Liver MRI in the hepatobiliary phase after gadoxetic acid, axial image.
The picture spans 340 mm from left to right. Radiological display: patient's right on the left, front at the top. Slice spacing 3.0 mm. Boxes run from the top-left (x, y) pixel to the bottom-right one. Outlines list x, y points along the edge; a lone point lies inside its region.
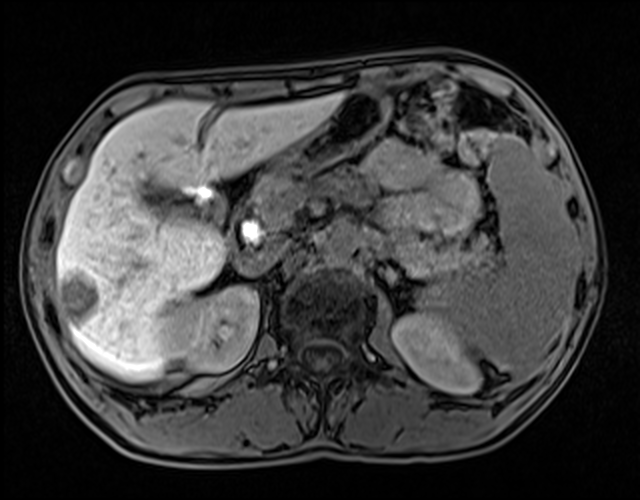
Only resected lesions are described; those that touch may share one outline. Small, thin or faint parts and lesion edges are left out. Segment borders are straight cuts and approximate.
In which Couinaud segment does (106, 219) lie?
S5.
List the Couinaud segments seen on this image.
S3, S4, S5 and S6.
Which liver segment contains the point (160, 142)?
S4.
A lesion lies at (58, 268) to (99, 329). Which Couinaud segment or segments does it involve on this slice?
S6.
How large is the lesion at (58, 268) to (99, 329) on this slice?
About 33 mm.
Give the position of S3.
Outline 340,90 345,92 345,97 333,111 295,141 241,171 206,177 202,152 208,132 224,108 291,104 323,98.
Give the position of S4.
Outline 168,102 197,102 205,106 195,138 205,170 201,181 174,185 142,175 100,147 104,138 132,114.
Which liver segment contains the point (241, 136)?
S3.